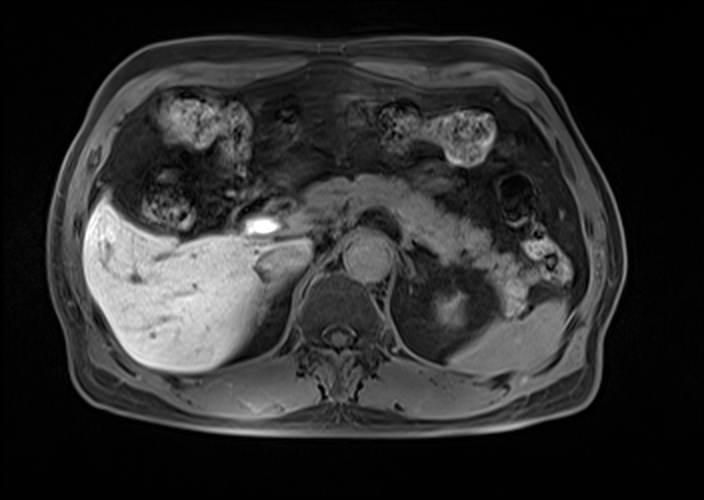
Hepatobiliary-phase MRI of the liver with Gd-EOB-DTPA, transverse slice.
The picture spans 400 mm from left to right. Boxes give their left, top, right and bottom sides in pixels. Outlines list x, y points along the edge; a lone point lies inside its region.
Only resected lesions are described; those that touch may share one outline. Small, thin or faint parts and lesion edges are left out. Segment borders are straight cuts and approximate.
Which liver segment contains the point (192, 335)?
Segment VI (right posterior section, inferior).
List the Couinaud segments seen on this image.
Segments V and VI.
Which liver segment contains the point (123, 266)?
Segment V (right anterior section, inferior).
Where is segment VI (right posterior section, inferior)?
Outline (256, 288) (259, 288) (259, 299) (239, 349) (225, 363) (201, 373) (170, 373) (142, 365) (122, 349) (102, 311) (102, 306) (117, 308).